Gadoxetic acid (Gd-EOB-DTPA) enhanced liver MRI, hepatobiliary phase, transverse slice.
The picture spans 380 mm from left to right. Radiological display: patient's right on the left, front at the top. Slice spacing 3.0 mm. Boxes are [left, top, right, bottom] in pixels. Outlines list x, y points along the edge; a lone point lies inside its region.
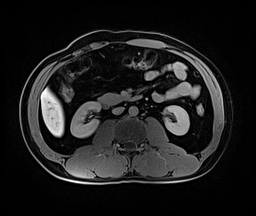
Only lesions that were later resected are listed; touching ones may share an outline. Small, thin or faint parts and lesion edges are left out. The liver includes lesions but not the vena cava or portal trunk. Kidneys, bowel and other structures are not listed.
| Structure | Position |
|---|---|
| liver | outline 45,89 47,89 57,101 61,110 63,119 63,128 60,135 53,134 45,123 41,106 41,95 |
| right paraspinal muscle group (erector spinae) | outline 108,154 114,154 126,160 126,170 120,175 99,176 94,172 92,173 92,176 75,175 70,172 66,167 66,161 71,157 86,155 102,156 |
| left paraspinal muscle group (erector spinae) | outline 149,153 191,156 197,159 197,169 192,173 179,176 173,176 171,171 159,176 143,175 136,170 134,166 134,161 136,158 |
No lesion that was later resected is cut by this slice.